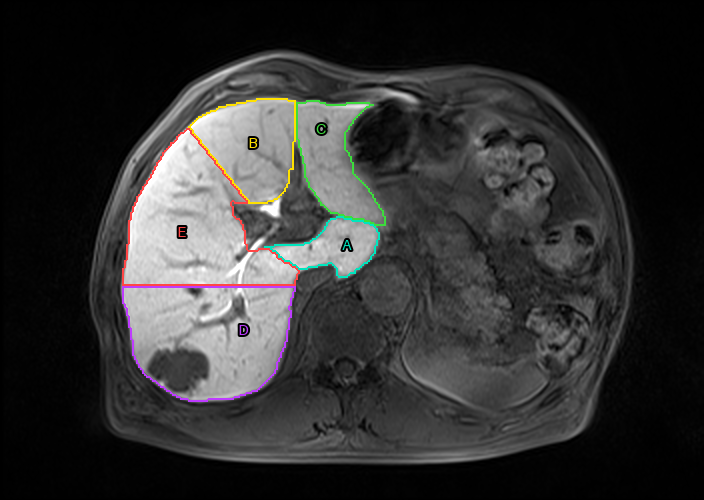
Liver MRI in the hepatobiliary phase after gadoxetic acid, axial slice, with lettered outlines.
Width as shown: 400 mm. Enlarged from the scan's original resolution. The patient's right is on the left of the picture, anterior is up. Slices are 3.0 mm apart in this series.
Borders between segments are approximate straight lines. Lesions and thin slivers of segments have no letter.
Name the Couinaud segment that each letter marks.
A: segment I (caudate lobe)
B: segment IV (left medial section)
C: segment III (left lateral section, inferior)
D: segment VI (right posterior section, inferior)
E: segment V (right anterior section, inferior)